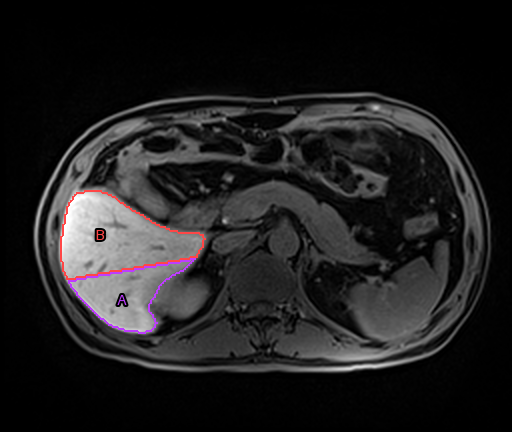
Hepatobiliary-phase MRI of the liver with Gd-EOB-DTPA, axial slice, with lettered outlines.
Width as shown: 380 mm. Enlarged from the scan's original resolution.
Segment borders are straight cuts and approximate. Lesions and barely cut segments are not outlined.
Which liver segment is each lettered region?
A: S6
B: S5